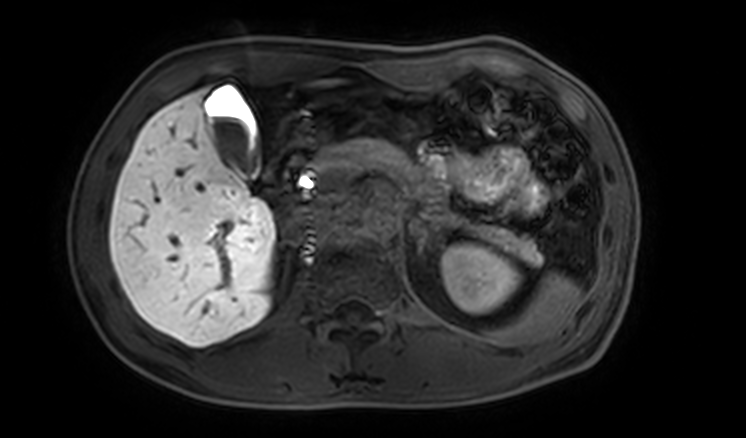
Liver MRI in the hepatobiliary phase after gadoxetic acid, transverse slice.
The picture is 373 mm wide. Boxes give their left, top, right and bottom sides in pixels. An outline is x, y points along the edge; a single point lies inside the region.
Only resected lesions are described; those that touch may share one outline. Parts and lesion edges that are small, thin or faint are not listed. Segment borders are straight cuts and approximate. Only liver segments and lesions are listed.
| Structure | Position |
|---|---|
| segment IV (left medial section) | outline (198, 90) (209, 90) (203, 96) (201, 109) (207, 122) (207, 133) (213, 142) (213, 147) (158, 113) (164, 104) (171, 104) (174, 100) (183, 100) (188, 94) |
| segment V (right anterior section, inferior) | outline (156, 112) (215, 148) (219, 165) (241, 182) (245, 195) (255, 194) (267, 202) (273, 218) (273, 255) (112, 263) (110, 220) (116, 180) (134, 134) |
| segment VI (right posterior section, inferior) | outline (264, 256) (273, 256) (273, 271) (265, 282) (267, 295) (275, 302) (273, 309) (257, 325) (197, 349) (170, 341) (148, 327) (128, 303) (112, 265) |
This slice passes through no resected lesion.